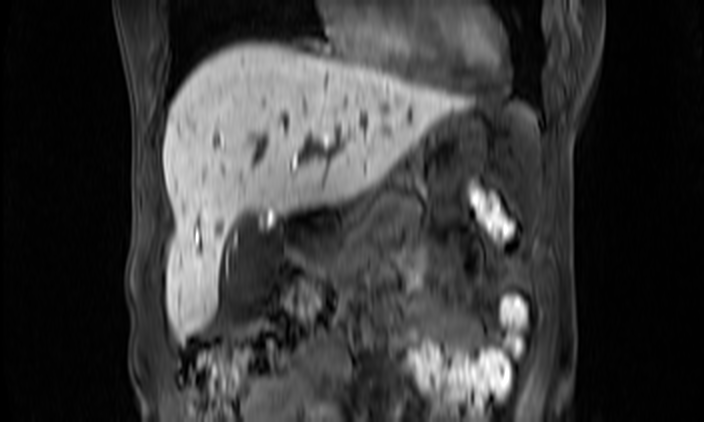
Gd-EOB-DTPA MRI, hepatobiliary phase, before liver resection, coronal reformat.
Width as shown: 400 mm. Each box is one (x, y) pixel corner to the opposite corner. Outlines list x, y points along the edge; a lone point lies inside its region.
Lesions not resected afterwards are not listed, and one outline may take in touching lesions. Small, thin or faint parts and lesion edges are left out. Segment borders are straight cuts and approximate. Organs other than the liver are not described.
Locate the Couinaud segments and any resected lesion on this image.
S2 lies at (375, 115). S3: (332, 178). S4 is seen at (299, 90). S5 lies at (204, 213). S8 lies at (216, 129).
This slice passes through no resected lesion.